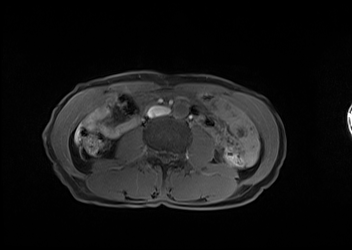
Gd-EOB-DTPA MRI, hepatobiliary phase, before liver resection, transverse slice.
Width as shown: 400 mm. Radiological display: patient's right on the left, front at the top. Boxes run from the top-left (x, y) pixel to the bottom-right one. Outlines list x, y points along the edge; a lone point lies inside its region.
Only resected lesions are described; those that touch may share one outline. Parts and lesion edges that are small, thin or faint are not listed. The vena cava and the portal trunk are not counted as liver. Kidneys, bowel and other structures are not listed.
The liver lies at outline 80,122 80,139 79,140 79,142 75,142 75,132 76,131 76,129 78,127 78,125 80,123.
This slice passes through no resected lesion.